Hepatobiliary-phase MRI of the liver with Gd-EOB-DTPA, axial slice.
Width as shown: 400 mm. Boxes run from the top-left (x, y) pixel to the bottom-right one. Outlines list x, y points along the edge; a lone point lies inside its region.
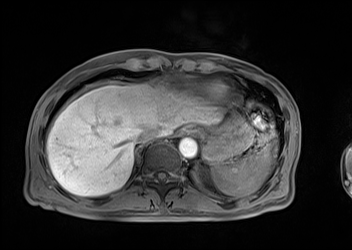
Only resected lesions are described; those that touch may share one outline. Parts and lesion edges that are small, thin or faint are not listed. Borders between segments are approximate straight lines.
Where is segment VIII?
Outline 69,107 70,109 90,115 137,124 145,127 130,135 125,141 51,168 47,156 47,140 55,120.
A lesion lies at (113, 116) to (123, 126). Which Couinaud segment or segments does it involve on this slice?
Segment VIII, extending into segment IV.
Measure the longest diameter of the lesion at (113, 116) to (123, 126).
About 14 mm.
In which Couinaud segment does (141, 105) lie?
Segment IV.
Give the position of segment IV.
Outline 111,85 146,85 160,91 160,123 152,122 147,124 146,126 143,126 137,123 94,115 70,108 79,97 83,96 89,91 101,86.
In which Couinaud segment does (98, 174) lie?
Segment VII.
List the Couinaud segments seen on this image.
Segments II, IV, VII and VIII.